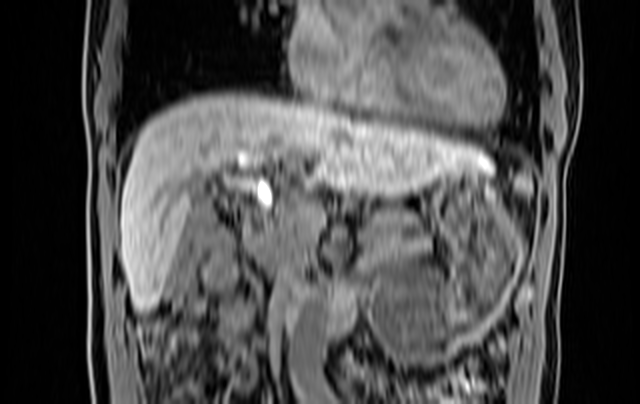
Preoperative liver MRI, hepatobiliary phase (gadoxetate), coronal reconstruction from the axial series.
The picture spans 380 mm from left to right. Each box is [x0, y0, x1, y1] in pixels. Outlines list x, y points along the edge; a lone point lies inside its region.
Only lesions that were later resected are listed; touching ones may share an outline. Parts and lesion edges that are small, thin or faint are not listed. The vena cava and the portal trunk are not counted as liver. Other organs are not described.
The liver occupies outline 203,96 316,106 349,121 412,121 448,131 450,141 480,146 495,170 492,176 439,176 424,191 409,191 406,201 383,201 372,191 309,191 294,167 307,176 313,161 205,171 187,183 187,220 159,301 152,312 135,312 120,251 132,147 155,116.
No resected lesion lies on this slice.